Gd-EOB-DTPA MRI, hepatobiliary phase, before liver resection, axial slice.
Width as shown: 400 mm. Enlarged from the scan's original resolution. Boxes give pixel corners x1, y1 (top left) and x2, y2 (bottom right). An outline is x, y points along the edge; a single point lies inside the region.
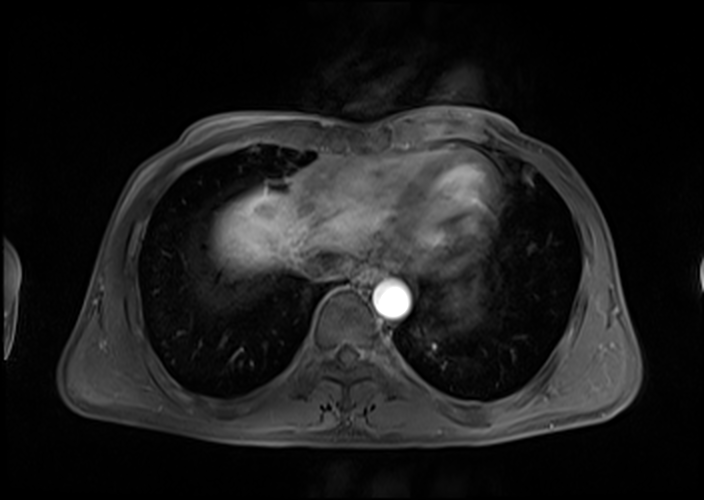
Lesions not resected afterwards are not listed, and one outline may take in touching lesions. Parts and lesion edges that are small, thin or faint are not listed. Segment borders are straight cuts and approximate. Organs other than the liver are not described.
{"segment VIII": "(261, 228)"}
This slice passes through no resected lesion.